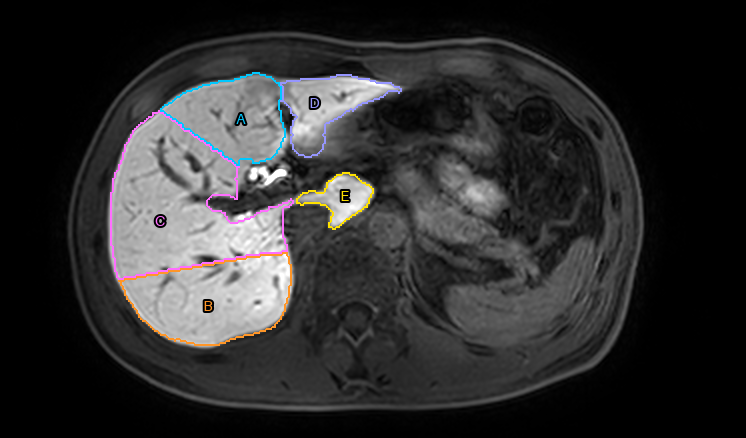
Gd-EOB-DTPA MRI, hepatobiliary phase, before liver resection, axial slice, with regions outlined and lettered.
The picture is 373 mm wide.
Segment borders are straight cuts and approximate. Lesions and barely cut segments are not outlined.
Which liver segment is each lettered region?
A: segment 4
B: segment 6
C: segment 5
D: segment 3
E: segment 1